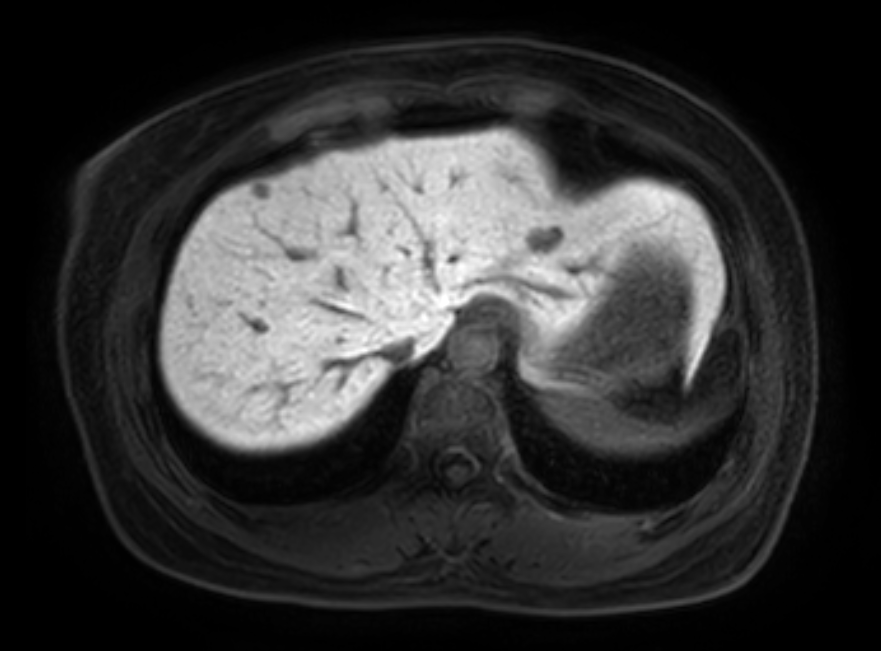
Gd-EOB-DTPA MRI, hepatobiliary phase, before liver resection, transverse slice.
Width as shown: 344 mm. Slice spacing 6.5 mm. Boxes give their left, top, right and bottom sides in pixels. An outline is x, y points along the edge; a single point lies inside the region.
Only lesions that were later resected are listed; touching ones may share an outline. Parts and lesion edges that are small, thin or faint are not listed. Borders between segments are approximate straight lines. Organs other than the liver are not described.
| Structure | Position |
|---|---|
| S1 | left=398, top=307, right=453, bottom=354 |
| S2 | outline (490, 130) (527, 141) (569, 199) (645, 181) (700, 209) (724, 284) (685, 391) (695, 295) (687, 267) (671, 257) (628, 258) (578, 323) (539, 352) (523, 311) (497, 295) (474, 296) (453, 311) (409, 313) (353, 150) |
| S4 | outline (339, 151) (353, 153) (408, 312) (397, 329) (200, 217) (219, 195) (236, 186) |
| S7 | outline (380, 351) (386, 371) (367, 400) (323, 436) (284, 447) (247, 449) (216, 439) (183, 411) (170, 389) |
| S8 | outline (199, 218) (396, 329) (400, 338) (379, 351) (170, 388) (160, 352) (163, 310) (180, 250) |
| hepatic lesion 1 | left=252, top=180, right=269, bottom=198; located in S4; longest diameter 8 mm here; hypointense relative to the liver |
| hepatic lesion 2 | left=527, top=227, right=563, bottom=253; located in S2; 15 mm across on this slice; darker than the surrounding parenchyma |